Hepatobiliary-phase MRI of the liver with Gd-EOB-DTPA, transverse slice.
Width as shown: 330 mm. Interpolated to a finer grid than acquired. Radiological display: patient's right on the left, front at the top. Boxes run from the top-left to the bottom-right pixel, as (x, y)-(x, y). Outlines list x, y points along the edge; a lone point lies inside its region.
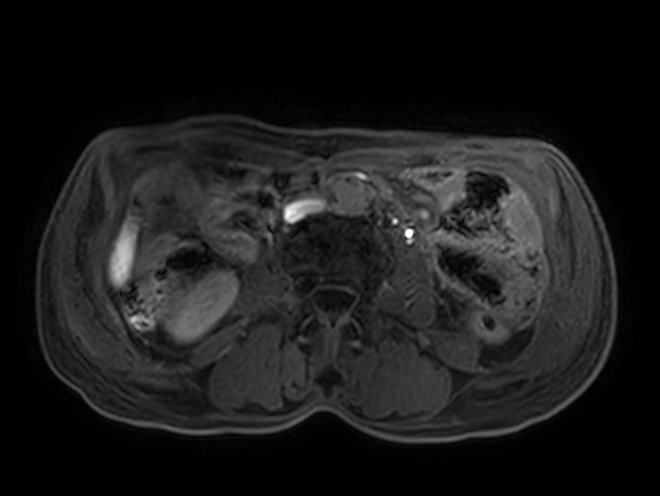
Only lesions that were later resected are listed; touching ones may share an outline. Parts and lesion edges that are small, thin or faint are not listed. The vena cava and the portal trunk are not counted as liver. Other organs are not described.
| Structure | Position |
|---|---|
| liver | outline (124, 232) (131, 234) (131, 261) (125, 277) (121, 281) (116, 281) (112, 275) (112, 258) (118, 247) (118, 240) |
| right paraspinal musculature | outline (266, 326) (279, 332) (278, 350) (297, 346) (305, 358) (303, 385) (291, 382) (296, 392) (305, 395) (292, 401) (282, 385) (277, 388) (281, 396) (277, 409) (268, 409) (255, 401) (239, 405) (222, 403) (212, 389) (216, 368) |
| left paraspinal musculature | outline (382, 340) (409, 342) (433, 364) (434, 370) (447, 372) (449, 397) (441, 407) (417, 413) (394, 409) (383, 417) (370, 417) (364, 411) (352, 381) (354, 362) (368, 350) (377, 352) |